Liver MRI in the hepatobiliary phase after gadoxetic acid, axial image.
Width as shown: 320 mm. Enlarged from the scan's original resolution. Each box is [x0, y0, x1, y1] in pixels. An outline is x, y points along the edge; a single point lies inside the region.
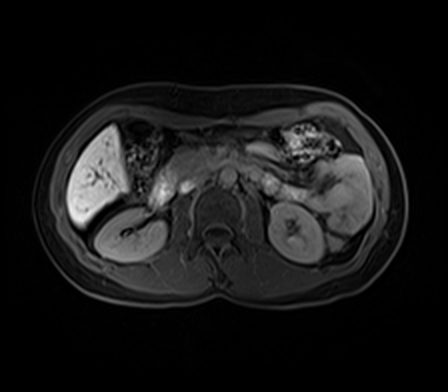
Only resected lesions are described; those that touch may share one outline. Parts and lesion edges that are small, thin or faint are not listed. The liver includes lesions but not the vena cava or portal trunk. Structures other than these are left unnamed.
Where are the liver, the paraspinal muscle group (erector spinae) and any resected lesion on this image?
The liver lies at [68, 126, 123, 223]. The right paraspinal muscle group (erector spinae) lies at [114, 252, 213, 293]. The left paraspinal muscle group (erector spinae) is seen at [222, 250, 321, 295].